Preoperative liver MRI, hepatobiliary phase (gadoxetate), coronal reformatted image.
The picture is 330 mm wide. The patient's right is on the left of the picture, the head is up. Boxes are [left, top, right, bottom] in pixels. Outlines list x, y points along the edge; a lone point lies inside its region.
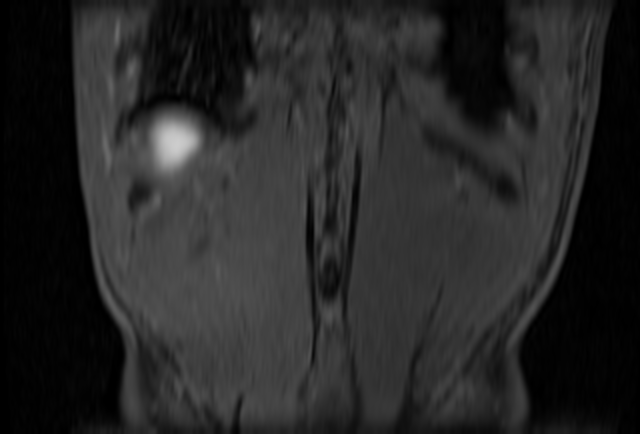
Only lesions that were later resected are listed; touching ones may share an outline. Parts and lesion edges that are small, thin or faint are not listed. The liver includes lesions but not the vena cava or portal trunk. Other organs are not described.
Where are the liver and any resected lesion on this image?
The liver is seen at outline 169,115 186,115 187,120 194,122 195,127 201,130 193,161 177,162 174,169 165,169 162,162 155,162 154,157 148,154 152,147 152,130 158,127 159,122 166,122.